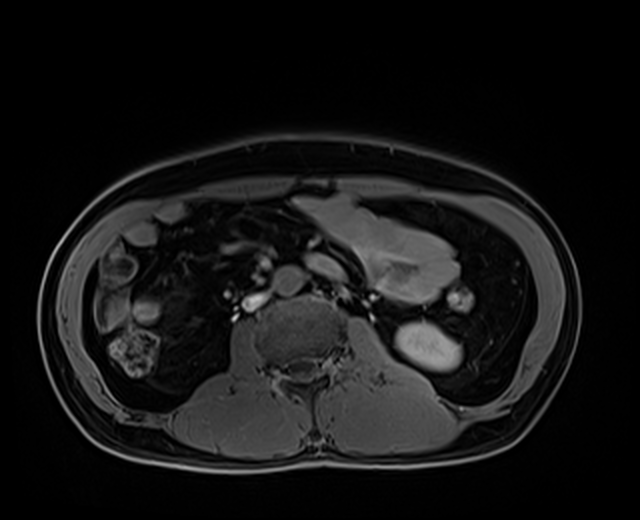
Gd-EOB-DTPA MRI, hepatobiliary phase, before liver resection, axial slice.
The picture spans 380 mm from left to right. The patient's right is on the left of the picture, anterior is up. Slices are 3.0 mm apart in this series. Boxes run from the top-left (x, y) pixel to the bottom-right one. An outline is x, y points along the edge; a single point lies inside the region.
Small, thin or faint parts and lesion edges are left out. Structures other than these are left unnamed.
The right paraspinal muscle group is seen at (174, 392) to (307, 455). The left paraspinal muscle group occupies (318, 380) to (453, 451).